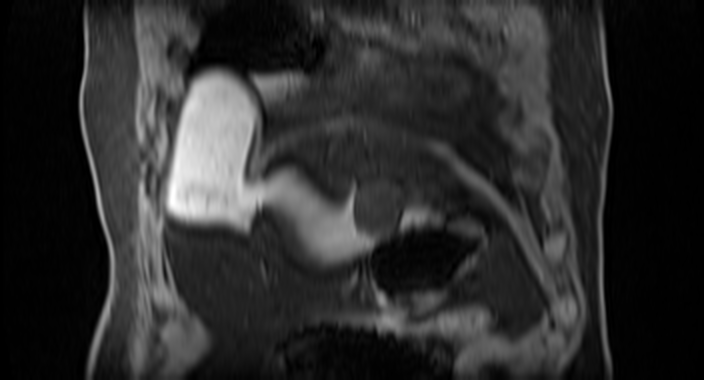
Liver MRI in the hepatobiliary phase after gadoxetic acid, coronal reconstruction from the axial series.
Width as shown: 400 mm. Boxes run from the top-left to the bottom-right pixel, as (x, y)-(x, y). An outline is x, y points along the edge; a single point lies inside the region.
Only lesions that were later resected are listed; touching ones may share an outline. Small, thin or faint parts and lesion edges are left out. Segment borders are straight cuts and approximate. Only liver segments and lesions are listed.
Segment II lies at outline (277, 174) (290, 174) (291, 178) (287, 178) (285, 183) (287, 185) (300, 185) (301, 189) (272, 189) (270, 180) (275, 179) and outline (365, 179) (400, 179) (401, 183) (399, 189) (356, 189). Segment III occupies outline (269, 190) (318, 190) (321, 206) (342, 206) (351, 190) (400, 190) (413, 199) (397, 212) (401, 220) (389, 236) (379, 236) (356, 258) (321, 263) (308, 257) (284, 210) (256, 205) (256, 196). Segment IV lies at outline (215, 74) (235, 80) (257, 117) (241, 188) (264, 190) (265, 194) (255, 196) (248, 226) (193, 226) (190, 221) (175, 221) (166, 215) (166, 180) (184, 106) (194, 85). Hepatic lesion: outline (365, 179) (400, 179) (399, 188) (391, 193) (413, 196) (412, 200) (389, 201) (391, 206) (402, 206) (403, 209) (397, 212) (401, 220) (391, 223) (395, 230) (389, 231) (387, 236) (358, 236) (352, 201) (356, 186) (362, 185), in segment III, measuring 40 mm on this slice, darker than the surrounding parenchyma.